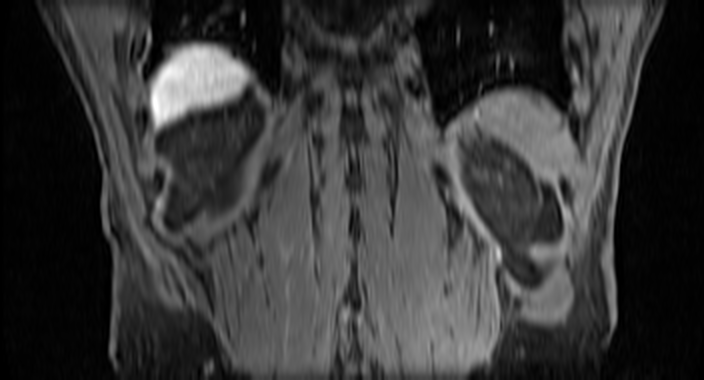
Liver MRI in the hepatobiliary phase after gadoxetic acid, coronal reformatted image.
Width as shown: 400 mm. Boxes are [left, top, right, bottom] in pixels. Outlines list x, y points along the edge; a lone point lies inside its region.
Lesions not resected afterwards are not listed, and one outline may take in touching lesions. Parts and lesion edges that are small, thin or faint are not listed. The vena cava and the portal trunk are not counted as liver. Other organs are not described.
The liver is seen at [150, 42, 247, 131]. Spleen: outline 509,95 513,100 532,100 529,109 551,122 551,146 546,152 539,152 518,131 509,131 506,126 484,125 490,101 506,100.
No lesion that was later resected is cut by this slice.